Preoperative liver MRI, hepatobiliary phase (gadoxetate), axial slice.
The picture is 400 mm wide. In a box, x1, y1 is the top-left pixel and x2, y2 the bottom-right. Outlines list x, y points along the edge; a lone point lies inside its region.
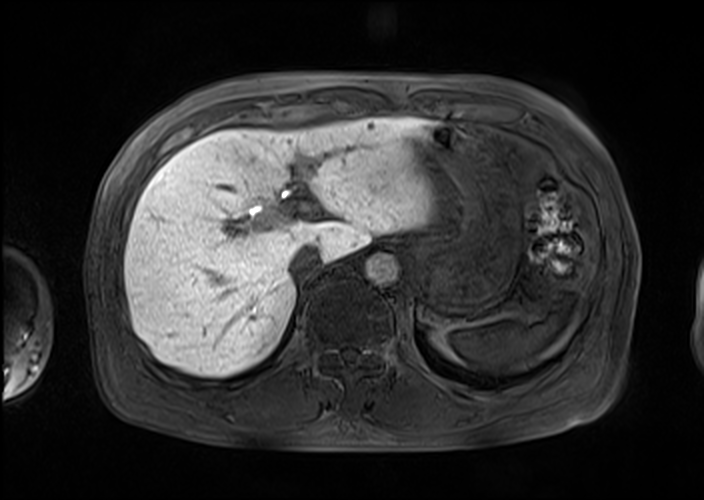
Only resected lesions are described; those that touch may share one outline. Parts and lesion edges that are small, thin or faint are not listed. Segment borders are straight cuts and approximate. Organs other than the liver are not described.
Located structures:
- Segment I: x1=294 y1=220 x2=371 y2=261
- Segment III: x1=302 y1=118 x2=431 y2=233
- Segment IV: outline 222,130 299,130 303,134 303,153 296,155 287,166 289,177 283,187 268,197 206,137
- Segment VII: x1=126 y1=270 x2=295 y2=375
- Segment VIII: outline 204,138 215,144 267,196 245,214 245,221 252,230 293,226 299,247 293,252 287,269 126,275 124,258 130,226 144,190 176,154